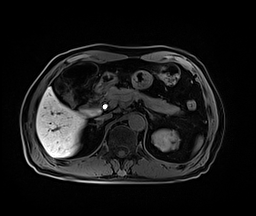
Liver MRI in the hepatobiliary phase after gadoxetic acid, transverse slice.
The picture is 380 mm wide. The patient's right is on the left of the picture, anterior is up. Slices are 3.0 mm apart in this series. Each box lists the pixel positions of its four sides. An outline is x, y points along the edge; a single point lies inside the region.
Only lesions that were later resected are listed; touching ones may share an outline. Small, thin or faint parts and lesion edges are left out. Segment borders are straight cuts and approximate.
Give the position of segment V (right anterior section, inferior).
Outline (49, 87) (51, 88) (52, 92) (57, 100) (70, 110) (82, 116) (83, 121) (36, 122) (37, 112) (40, 102) (45, 91).
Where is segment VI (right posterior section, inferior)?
left=36, top=122, right=83, bottom=157.
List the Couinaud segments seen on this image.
Segments V and VI.
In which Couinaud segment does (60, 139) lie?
Segment VI (right posterior section, inferior).